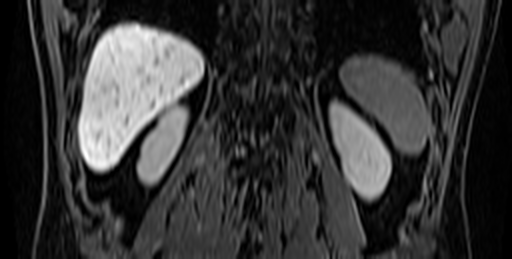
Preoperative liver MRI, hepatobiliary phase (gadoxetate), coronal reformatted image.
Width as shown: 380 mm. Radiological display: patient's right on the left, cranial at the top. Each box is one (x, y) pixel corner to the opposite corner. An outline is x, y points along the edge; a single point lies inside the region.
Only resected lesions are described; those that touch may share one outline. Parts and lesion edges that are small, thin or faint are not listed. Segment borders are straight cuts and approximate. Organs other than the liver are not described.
Segment VI is seen at (78, 77) to (199, 169). Segment VII occupies (88, 24) to (203, 76).